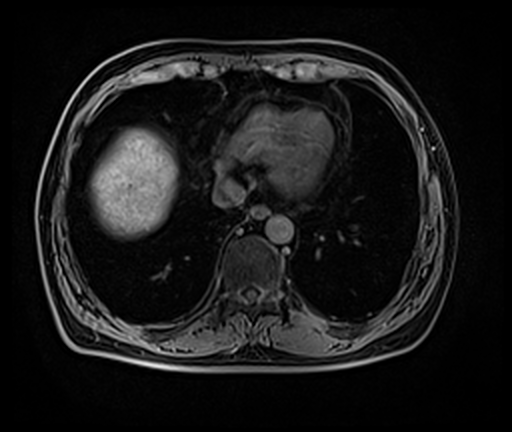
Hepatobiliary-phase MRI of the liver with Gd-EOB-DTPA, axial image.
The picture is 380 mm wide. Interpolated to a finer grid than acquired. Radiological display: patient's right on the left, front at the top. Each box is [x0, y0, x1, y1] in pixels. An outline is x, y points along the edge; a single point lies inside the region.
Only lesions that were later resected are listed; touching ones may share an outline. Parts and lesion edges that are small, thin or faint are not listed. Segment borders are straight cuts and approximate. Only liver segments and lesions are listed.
Segment IV is seen at outline 130,130 149,132 163,144 175,164 175,177 160,173 112,151 122,134. Segment VIII lies at outline 110,152 175,178 167,213 153,227 129,233 116,233 104,225 94,203 92,178 104,156.
This slice passes through no resected lesion.